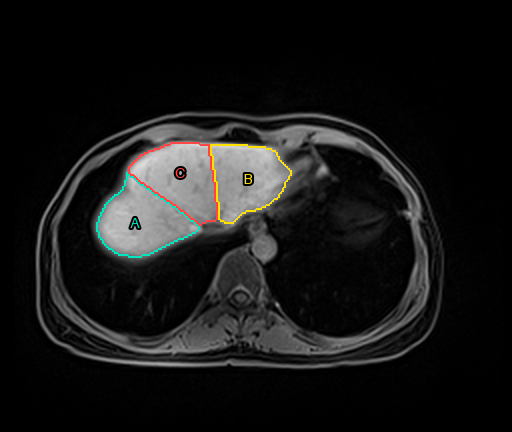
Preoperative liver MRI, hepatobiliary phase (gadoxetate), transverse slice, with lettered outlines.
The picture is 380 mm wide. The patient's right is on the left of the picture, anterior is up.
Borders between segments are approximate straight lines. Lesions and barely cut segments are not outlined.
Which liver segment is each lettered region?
A: Couinaud segment VIII
B: Couinaud segment II
C: Couinaud segment IV